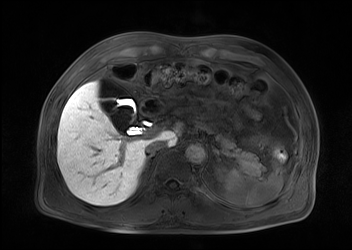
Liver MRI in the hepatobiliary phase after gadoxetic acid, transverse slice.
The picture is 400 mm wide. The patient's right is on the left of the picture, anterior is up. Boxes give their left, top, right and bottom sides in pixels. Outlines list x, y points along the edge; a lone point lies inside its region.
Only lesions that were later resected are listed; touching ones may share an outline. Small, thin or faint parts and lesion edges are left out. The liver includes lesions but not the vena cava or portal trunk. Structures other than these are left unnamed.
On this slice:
- Liver: outline (89, 83) (96, 84) (98, 105) (116, 130) (121, 141) (126, 143) (138, 140) (149, 141) (155, 139) (164, 131) (176, 132) (176, 141) (172, 146) (169, 146) (165, 140) (155, 140) (144, 147) (144, 159) (137, 176) (134, 190) (126, 198) (113, 204) (94, 204) (75, 195) (67, 185) (58, 163) (58, 129) (63, 110) (71, 96) (79, 88)
- Spleen: left=228, top=174, right=281, bottom=204
No resected lesion lies on this slice.